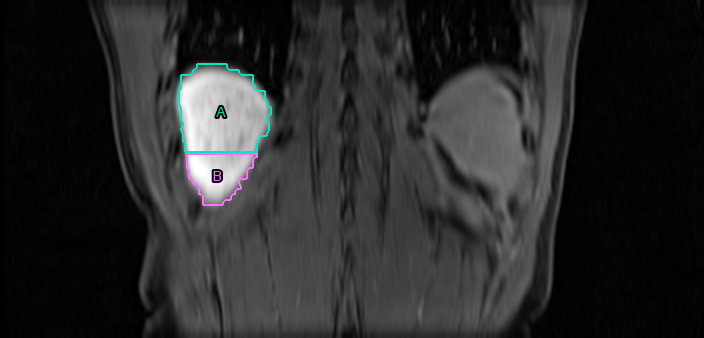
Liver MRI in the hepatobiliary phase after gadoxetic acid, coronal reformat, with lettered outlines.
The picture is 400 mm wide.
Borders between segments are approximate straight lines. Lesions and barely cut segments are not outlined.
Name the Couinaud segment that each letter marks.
A: segment VII
B: segment VI